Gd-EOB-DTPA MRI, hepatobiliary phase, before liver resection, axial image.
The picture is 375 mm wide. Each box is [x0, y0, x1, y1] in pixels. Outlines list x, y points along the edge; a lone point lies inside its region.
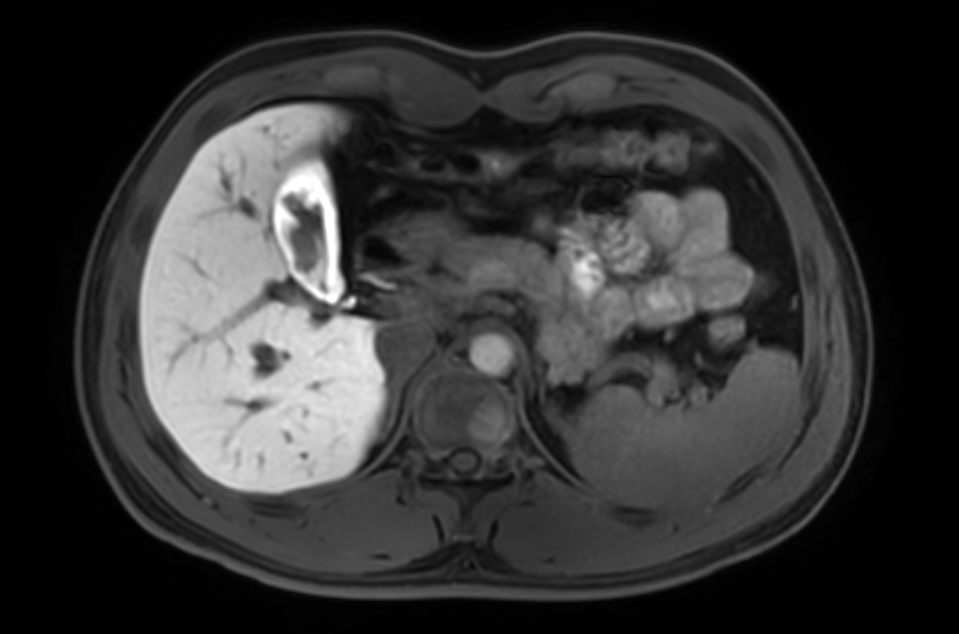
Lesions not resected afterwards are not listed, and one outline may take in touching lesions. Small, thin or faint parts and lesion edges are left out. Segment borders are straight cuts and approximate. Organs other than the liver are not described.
Segment IV is seen at outline 288,104 321,104 335,111 337,124 280,168 267,195 210,139 260,111. Segment V occupies outline 208,141 266,194 264,227 284,262 284,277 268,287 268,295 285,306 305,308 315,322 330,322 333,317 362,319 374,333 374,353 141,357 139,290 148,248 171,194. Segment VI lies at [144, 354, 383, 492].